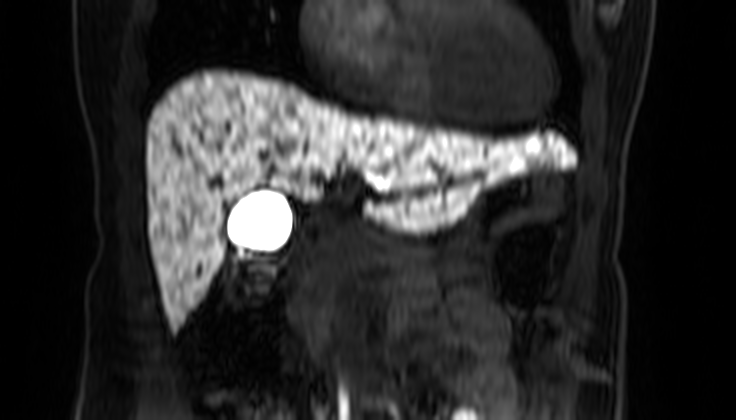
Preoperative liver MRI, hepatobiliary phase (gadoxetate), coronal reformatted image.
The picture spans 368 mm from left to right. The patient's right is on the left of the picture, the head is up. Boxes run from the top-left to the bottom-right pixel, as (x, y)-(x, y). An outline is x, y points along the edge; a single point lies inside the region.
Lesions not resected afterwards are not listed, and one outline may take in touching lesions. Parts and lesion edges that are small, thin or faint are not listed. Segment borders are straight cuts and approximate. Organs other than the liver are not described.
Segment II (left lateral section, superior): (332, 108)-(577, 171). Segment III (left lateral section, inferior) lies at (360, 172)-(531, 239). Segment IV (left medial section): outline (270, 76) (333, 105) (335, 171) (323, 181) (316, 199) (303, 199) (288, 191) (256, 191) (262, 166) (260, 141) (268, 138) (272, 126). Segment V (right anterior section, inferior) is seen at (150, 184)-(255, 335). Segment VIII (right anterior section, superior) occupies (146, 68)-(271, 183).
No resected lesion lies on this slice.